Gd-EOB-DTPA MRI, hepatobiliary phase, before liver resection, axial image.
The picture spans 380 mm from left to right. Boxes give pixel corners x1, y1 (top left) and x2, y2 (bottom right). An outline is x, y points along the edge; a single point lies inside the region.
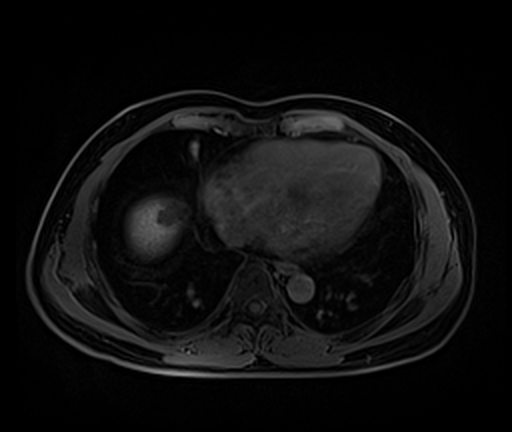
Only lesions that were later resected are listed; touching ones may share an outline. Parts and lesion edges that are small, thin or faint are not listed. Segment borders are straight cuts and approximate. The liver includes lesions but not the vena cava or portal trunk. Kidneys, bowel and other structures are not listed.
The liver lies at x1=128 y1=200 x2=183 y2=255. The lesion is seen at x1=158 y1=206 x2=183 y2=227, in S8, 22 mm across on this slice, darker than the surrounding parenchyma.